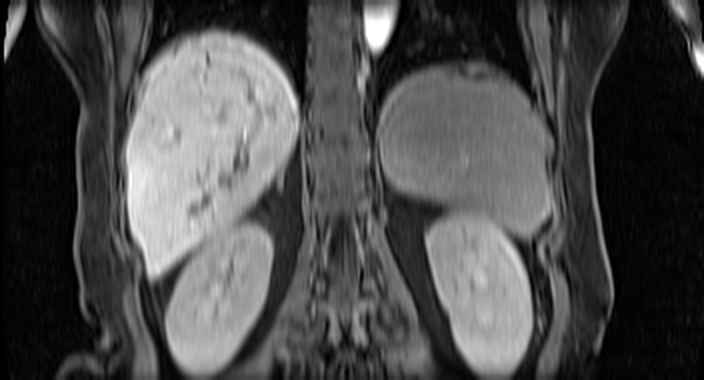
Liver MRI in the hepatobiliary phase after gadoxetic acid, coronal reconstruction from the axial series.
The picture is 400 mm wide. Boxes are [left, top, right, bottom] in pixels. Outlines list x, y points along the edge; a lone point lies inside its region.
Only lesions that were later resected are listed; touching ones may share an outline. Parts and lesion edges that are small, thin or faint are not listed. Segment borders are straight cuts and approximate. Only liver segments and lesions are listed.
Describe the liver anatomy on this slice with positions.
Segment VI lies at (172, 208). Segment VII is seen at (216, 99). Liver lesion: [190, 37, 199, 46], located in segment VII, longest diameter 6 mm here.